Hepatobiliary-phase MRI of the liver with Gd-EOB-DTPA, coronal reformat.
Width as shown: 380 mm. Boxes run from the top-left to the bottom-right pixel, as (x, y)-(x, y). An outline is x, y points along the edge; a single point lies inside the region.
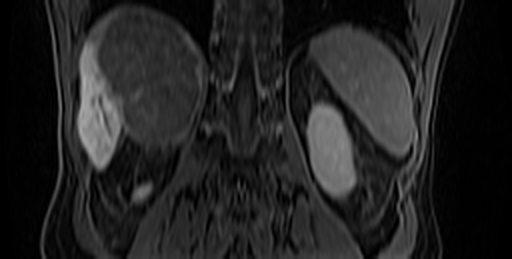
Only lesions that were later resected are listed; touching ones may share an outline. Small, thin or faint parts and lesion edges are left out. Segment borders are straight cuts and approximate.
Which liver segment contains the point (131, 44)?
Segment VII.
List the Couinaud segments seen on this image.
Segments VI and VII.
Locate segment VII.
Outline (117, 8) (148, 8) (178, 20) (177, 27) (187, 33) (203, 57) (201, 71) (205, 79) (84, 80) (80, 71) (80, 57) (86, 47) (84, 41) (90, 39) (94, 21).
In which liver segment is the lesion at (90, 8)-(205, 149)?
Segments VI and VII.